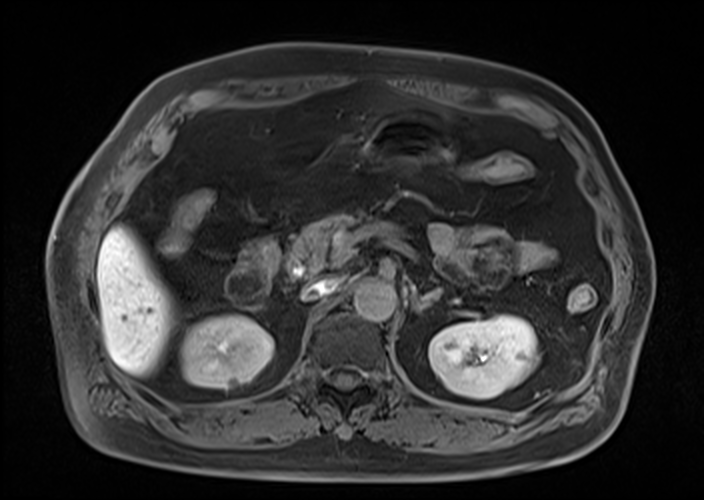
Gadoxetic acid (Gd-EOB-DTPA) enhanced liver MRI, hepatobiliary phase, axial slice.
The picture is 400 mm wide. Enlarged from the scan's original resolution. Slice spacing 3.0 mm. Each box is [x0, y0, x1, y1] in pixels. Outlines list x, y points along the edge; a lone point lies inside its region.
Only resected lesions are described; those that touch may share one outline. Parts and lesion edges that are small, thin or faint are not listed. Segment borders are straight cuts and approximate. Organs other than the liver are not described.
On this slice:
- Segment V (right anterior section, inferior): outline 112,222 121,224 139,240 165,293 100,293 98,254
- Segment VI (right posterior section, inferior): outline 100,294 169,296 173,310 171,337 159,363 149,375 130,375 112,359 102,337
No lesion that was later resected is cut by this slice.